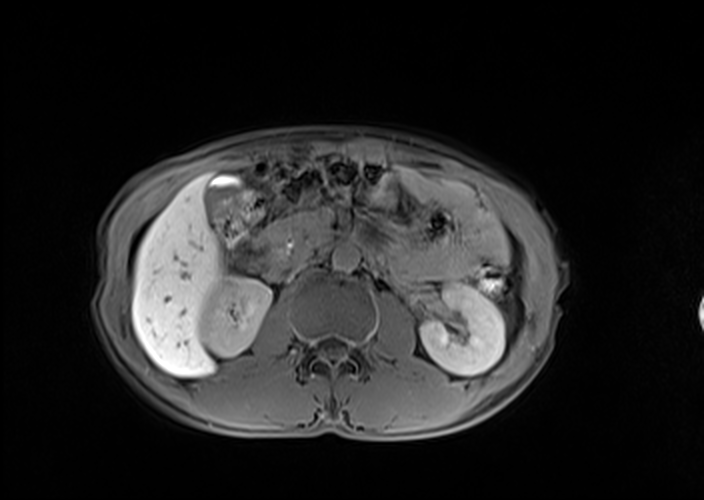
Gd-EOB-DTPA MRI, hepatobiliary phase, before liver resection, transverse slice.
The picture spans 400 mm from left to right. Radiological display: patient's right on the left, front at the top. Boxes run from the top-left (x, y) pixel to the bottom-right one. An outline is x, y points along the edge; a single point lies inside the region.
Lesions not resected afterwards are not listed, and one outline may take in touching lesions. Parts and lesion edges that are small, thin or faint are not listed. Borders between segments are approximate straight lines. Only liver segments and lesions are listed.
Segment V (right anterior section, inferior) lies at (134, 180) to (217, 295). Segment VI (right posterior section, inferior) is seen at (132, 292) to (213, 375).
No lesion that was later resected is cut by this slice.